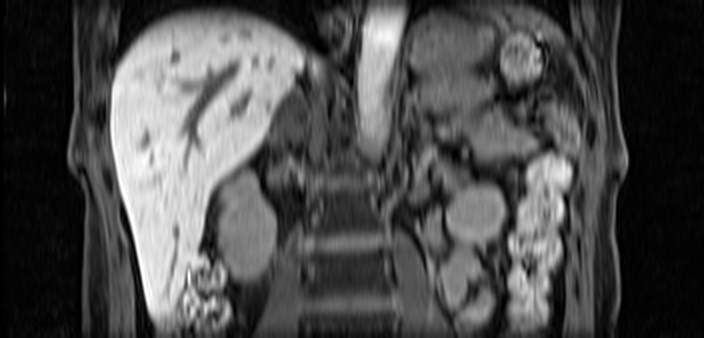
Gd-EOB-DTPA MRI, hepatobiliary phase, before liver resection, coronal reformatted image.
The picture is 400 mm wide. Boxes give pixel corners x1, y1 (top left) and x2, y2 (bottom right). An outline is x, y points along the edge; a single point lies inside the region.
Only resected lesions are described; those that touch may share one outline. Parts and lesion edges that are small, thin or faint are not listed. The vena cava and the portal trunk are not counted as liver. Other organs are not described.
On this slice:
- Liver: outline 178,11 239,11 251,21 266,21 275,32 286,32 305,56 293,70 289,93 279,109 271,112 269,130 255,157 211,191 197,257 185,265 175,310 164,321 153,321 110,141 112,85 132,43